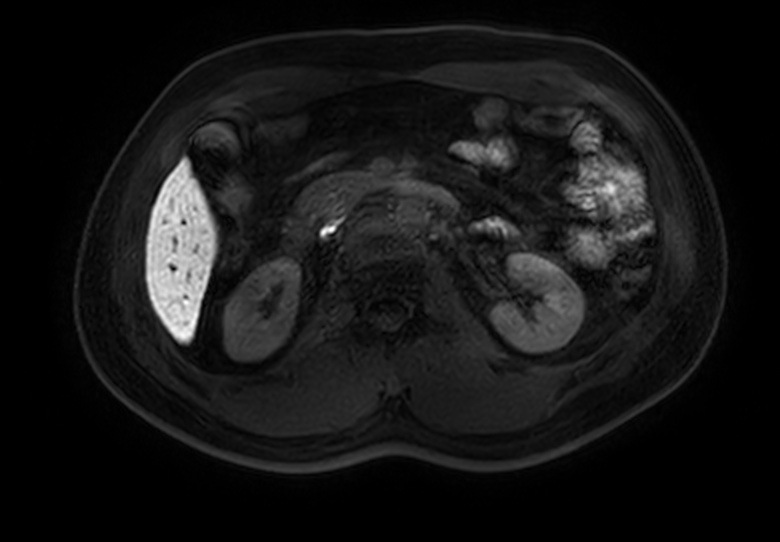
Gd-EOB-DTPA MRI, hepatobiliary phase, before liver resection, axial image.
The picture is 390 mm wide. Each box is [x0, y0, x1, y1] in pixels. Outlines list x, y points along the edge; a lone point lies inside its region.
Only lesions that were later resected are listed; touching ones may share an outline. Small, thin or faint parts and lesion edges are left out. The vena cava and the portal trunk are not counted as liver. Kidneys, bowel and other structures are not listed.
{"liver": "[146, 160, 215, 347]", "right paraspinal musculature": "[220, 342, 389, 433]", "left paraspinal musculature": "[398, 340, 553, 431]"}